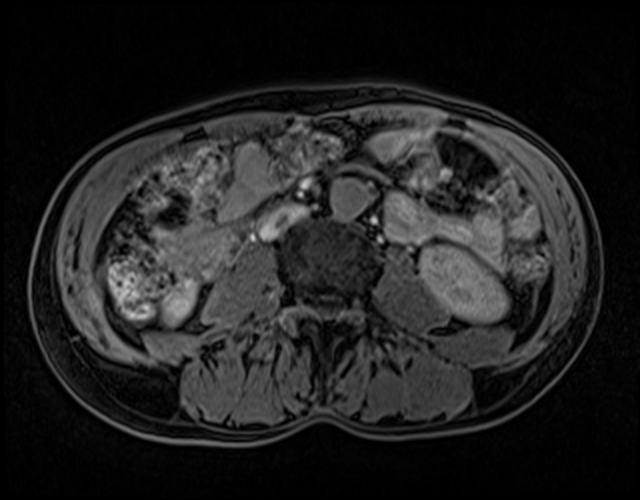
Preoperative liver MRI, hepatobiliary phase (gadoxetate), transverse slice.
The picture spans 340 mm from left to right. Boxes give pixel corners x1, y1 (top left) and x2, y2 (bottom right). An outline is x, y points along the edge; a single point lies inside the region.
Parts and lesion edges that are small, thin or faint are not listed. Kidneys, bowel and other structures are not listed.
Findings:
- Right back muscle group (paraspinal): x1=180 y1=350 x2=307 y2=425
- Left back muscle group (paraspinal): x1=338 y1=356 x2=471 y2=421